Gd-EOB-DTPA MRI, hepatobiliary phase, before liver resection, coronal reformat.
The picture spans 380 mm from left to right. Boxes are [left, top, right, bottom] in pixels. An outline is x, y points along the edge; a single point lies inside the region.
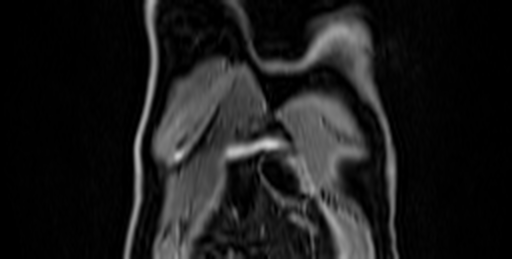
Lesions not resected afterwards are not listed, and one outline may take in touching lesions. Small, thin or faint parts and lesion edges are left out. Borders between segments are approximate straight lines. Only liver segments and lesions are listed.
On this slice:
- Segment III (left lateral section, inferior): outline 228,142 287,142 289,148 260,149 259,152 254,153 252,157 225,157 224,150
This slice passes through no resected lesion.